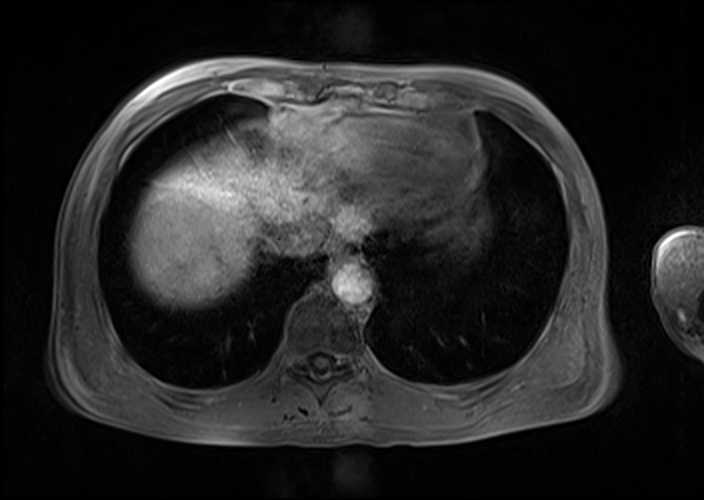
Gd-EOB-DTPA MRI, hepatobiliary phase, before liver resection, transverse slice.
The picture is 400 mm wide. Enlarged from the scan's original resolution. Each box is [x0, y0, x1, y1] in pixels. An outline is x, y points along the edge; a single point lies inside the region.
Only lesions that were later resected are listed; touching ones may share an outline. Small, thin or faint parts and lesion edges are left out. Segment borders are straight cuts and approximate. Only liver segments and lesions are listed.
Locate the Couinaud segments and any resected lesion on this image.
Segment 7 occupies outline 154,176 251,222 253,235 249,247 239,262 233,281 221,295 201,303 174,305 134,279 126,238 138,198. Segment 8 is seen at outline 212,150 241,152 275,198 257,223 154,175 162,166 178,158. The liver lesion lies at outline 180,194 217,204 235,224 237,249 235,277 221,295 201,303 174,305 140,285 130,263 130,248 132,232 150,208 162,198, in segment 7, 65 mm across on this slice, hypointense relative to the liver.